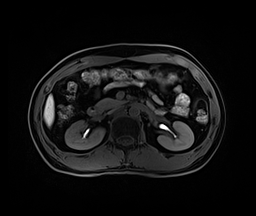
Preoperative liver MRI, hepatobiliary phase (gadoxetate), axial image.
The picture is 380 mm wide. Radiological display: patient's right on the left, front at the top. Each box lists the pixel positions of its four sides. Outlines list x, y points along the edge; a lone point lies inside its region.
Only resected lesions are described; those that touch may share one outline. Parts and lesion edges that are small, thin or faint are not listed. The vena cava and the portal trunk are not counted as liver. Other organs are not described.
Liver: left=44, top=94, right=54, bottom=127. Right back muscle group (paraspinal): left=66, top=146, right=123, bottom=168. The left back muscle group (paraspinal) lies at left=127, top=147, right=187, bottom=168.
This slice passes through no resected lesion.